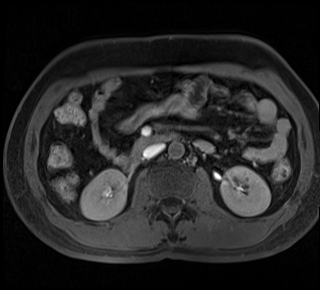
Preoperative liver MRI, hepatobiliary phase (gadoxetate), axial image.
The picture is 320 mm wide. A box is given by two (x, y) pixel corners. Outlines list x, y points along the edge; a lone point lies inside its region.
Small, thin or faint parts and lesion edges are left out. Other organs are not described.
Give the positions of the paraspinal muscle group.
The right paraspinal muscle group lies at (73, 216)-(171, 249). Left paraspinal muscle group: (177, 214)-(269, 248).